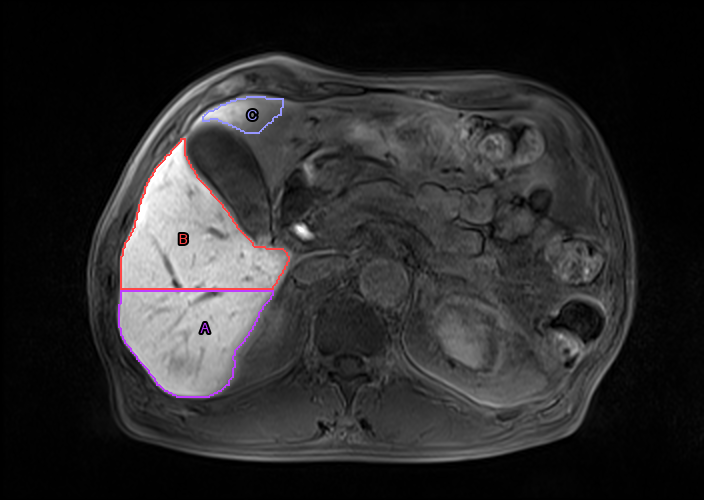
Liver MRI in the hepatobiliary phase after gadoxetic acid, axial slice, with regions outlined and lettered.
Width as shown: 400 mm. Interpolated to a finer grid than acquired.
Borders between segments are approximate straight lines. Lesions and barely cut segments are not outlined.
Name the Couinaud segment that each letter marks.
A: segment VI
B: segment V
C: segment IV